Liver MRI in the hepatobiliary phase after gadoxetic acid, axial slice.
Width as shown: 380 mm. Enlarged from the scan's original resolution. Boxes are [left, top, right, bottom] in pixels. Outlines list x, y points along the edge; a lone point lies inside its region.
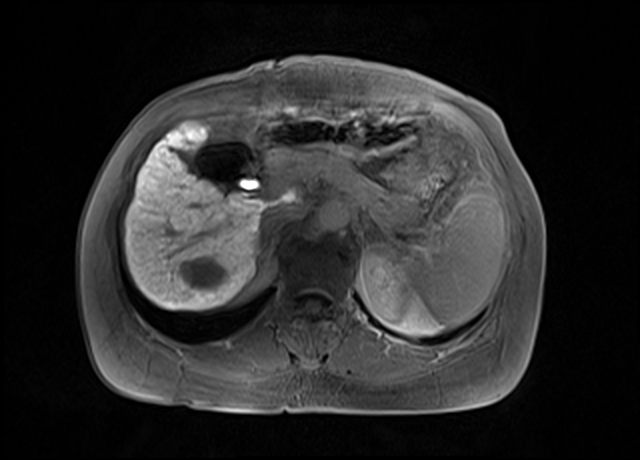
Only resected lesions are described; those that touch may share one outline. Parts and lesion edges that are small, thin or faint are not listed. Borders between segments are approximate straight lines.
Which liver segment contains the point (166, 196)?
Segment 5.
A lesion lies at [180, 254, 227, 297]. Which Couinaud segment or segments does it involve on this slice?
Segment 6.
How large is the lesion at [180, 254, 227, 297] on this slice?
About 30 mm.
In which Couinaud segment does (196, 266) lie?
Segment 6.
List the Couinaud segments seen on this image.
Segments 4, 5 and 6.